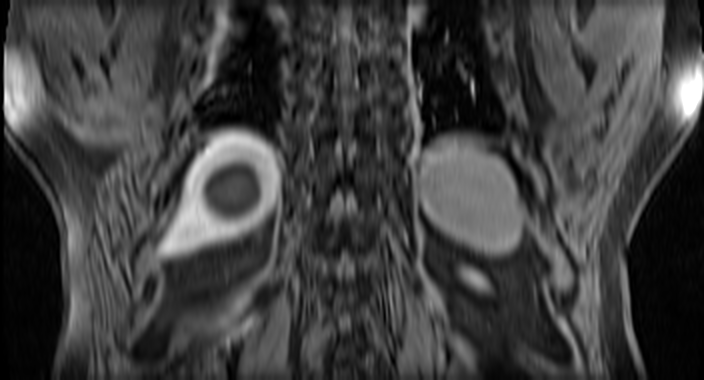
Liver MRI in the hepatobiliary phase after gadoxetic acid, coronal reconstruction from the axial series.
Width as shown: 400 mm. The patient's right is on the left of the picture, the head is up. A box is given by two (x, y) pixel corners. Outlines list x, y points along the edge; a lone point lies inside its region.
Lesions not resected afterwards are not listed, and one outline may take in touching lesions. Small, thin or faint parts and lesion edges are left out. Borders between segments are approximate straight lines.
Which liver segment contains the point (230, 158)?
Segment VII.
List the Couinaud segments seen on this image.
Segments VI and VII.
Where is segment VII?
Outline (217, 132) (252, 132) (261, 143) (267, 143) (273, 167) (279, 170) (279, 183) (186, 184) (188, 170) (198, 162) (200, 149).
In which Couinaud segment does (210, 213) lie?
Segment VI.